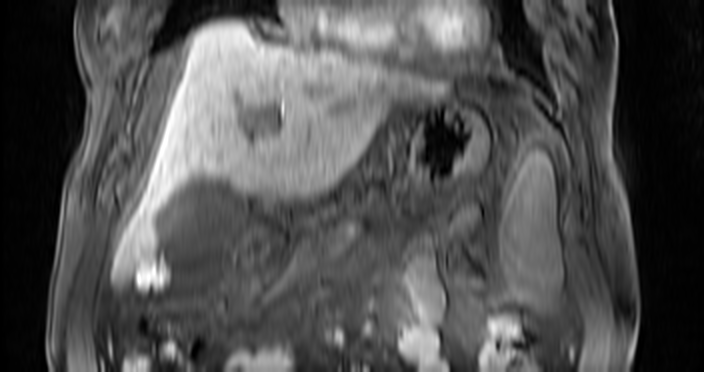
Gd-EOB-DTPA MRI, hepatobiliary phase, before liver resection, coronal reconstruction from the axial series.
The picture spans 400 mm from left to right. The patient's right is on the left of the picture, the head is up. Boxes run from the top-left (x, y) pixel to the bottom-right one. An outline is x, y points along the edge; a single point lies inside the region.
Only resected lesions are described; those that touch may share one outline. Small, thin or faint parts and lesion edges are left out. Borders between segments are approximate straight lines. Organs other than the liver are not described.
Segment 2: outline 311,52 350,52 353,58 380,58 385,70 406,70 409,76 434,76 437,81 444,81 449,91 444,98 395,98 382,121 258,121 258,111 270,103 272,94 294,85. Segment 3 occupies outline 254,122 379,122 379,126 375,138 369,140 365,161 355,162 344,179 335,179 322,191 237,191 232,181 242,178 240,170 250,155. Segment 4: outline 215,17 238,17 257,47 303,47 309,53 293,85 273,92 257,111 257,121 239,123 245,134 253,134 240,179 203,179 176,156 158,156 190,47 198,45 198,36. Segment 5 is seen at outline 157,157 176,157 179,163 194,169 195,173 168,202 155,210 155,254 148,261 139,261 122,284 113,284 110,268 116,260 122,233 128,231 128,222 134,219.
This slice passes through no resected lesion.